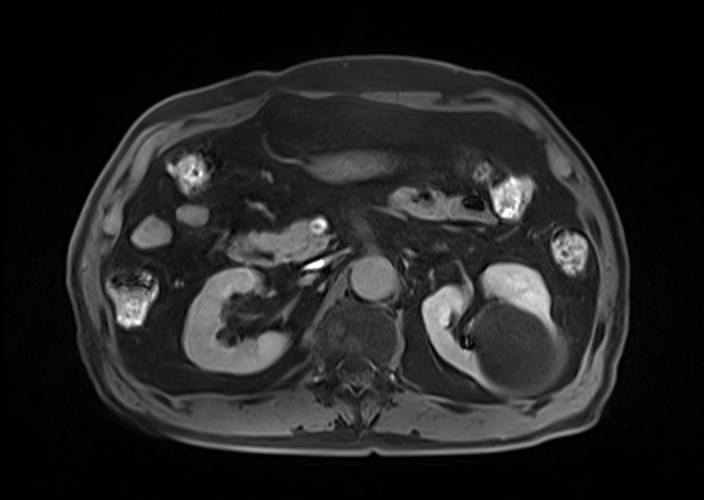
Liver MRI in the hepatobiliary phase after gadoxetic acid, axial slice.
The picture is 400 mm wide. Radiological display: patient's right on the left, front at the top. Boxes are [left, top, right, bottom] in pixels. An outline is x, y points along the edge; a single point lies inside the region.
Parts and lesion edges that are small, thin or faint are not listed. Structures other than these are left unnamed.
{"right paraspinal muscle group (erector spinae)": "outline 280,398 311,398 324,410 345,402 353,415 349,423 338,419 335,431 296,427 289,435 222,431 198,425 188,415 188,408 198,402 245,410", "left paraspinal muscle group (erector spinae)": "outline 372,396 384,412 393,410 398,398 405,398 470,416 509,408 533,416 533,423 521,431 485,437 424,437 415,429 409,433 374,431 376,422 364,417 364,404"}